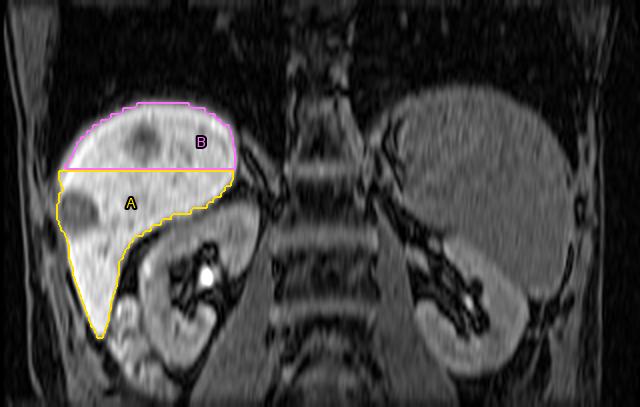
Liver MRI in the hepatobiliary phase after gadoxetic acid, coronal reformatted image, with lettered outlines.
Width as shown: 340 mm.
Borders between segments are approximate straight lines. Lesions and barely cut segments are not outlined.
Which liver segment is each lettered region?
A: segment VI
B: segment VII